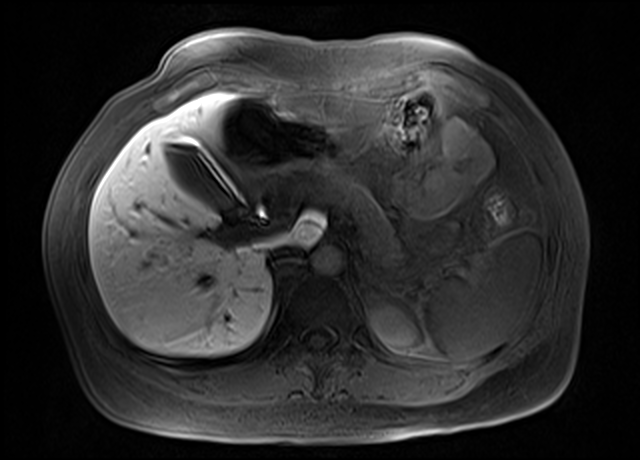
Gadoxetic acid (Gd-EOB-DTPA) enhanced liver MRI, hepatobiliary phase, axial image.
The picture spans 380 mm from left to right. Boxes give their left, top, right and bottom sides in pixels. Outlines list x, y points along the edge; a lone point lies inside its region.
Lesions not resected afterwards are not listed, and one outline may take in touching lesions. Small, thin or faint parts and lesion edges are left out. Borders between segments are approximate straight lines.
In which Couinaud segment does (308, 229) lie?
Segment I.
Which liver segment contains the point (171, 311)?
Segment VI.
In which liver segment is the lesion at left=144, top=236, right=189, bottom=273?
Segment V.
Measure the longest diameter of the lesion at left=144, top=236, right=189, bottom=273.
About 28 mm.
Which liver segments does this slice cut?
Segments I, IV, V and VI.
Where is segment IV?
Outline (212, 94) (227, 96) (225, 101) (217, 108) (217, 119) (215, 120) (215, 131) (213, 133) (178, 129) (160, 137) (152, 129) (154, 122) (171, 116) (176, 110) (190, 102) (195, 102) (204, 96) (211, 96).
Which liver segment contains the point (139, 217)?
Segment V.